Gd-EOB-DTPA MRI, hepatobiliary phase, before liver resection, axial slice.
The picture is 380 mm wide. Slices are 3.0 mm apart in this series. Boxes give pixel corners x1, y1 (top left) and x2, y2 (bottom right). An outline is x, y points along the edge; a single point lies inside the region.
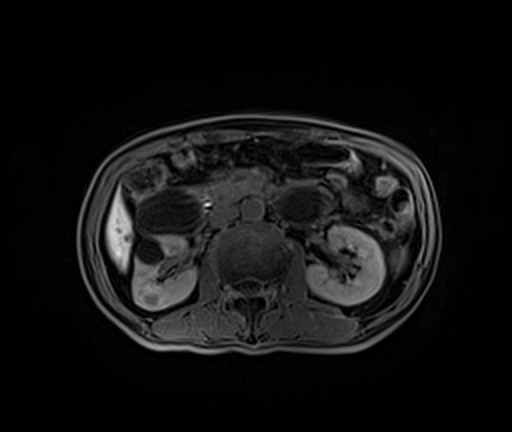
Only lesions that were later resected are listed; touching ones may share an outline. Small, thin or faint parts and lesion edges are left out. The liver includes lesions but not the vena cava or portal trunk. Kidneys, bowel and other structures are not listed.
{"liver": "x1=106 y1=182 x2=131 y2=271", "right paraspinal muscle group": "x1=154 y1=292 x2=249 y2=339", "left paraspinal muscle group": "x1=262 y1=300 x2=355 y2=339"}
No resected lesion lies on this slice.